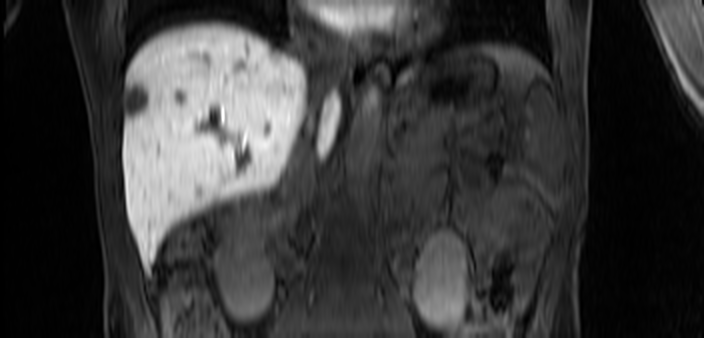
Gd-EOB-DTPA MRI, hepatobiliary phase, before liver resection, coronal reconstruction from the axial series.
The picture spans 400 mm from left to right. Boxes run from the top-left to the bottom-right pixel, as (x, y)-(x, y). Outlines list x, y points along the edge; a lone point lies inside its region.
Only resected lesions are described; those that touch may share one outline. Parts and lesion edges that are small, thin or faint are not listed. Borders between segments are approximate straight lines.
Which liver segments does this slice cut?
Segments I, V and VIII.
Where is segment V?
Outline (124, 137) (287, 137) (287, 151) (270, 189) (255, 189) (253, 194) (241, 194) (238, 200) (209, 200) (198, 210) (191, 210) (188, 216) (173, 221) (157, 244) (157, 252) (149, 265) (151, 273) (145, 274) (126, 209).
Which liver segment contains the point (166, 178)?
Segment V.
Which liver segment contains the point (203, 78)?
Segment VIII.
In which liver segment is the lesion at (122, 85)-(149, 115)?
Segment VIII.